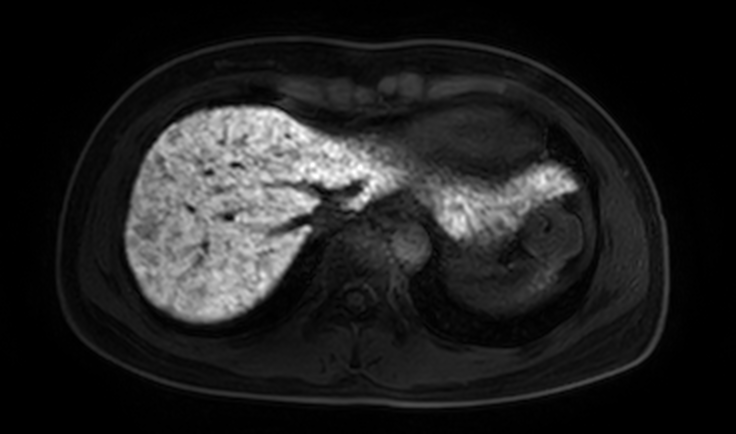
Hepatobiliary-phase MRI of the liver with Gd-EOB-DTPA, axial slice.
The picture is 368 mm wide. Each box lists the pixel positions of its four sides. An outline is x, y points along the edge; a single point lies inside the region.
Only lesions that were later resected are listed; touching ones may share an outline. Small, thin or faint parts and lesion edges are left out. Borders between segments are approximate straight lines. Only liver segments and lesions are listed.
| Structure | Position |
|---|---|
| segment II (left lateral section, superior) | outline (332, 134) (355, 138) (366, 148) (379, 146) (399, 189) (373, 199) (334, 189) and outline (542, 168) (555, 168) (563, 172) (575, 187) (551, 199) (544, 199) (519, 215) (486, 223) (471, 231) (448, 235) (440, 229) (428, 201) (432, 188) (444, 184) (473, 184) (488, 190) (499, 190) |
| segment IV (left medial section) | outline (240, 106) (277, 108) (331, 132) (333, 189) (322, 191) (310, 183) (303, 173) (224, 109) |
| segment VII (right posterior section, superior) | outline (302, 222) (305, 231) (295, 255) (271, 289) (251, 307) (221, 323) (196, 323) (156, 309) (146, 301) (134, 277) |
| segment VIII (right anterior section, superior) | outline (218, 108) (229, 112) (317, 186) (321, 201) (301, 223) (134, 275) (126, 249) (126, 232) (132, 194) (146, 156) (158, 136) (182, 116) |
| focal liver lesion | outline (548, 202) (569, 208) (581, 226) (577, 253) (561, 265) (532, 259) (526, 249) (526, 226) (534, 210); longest diameter 32 mm here; darker than the surrounding parenchyma |